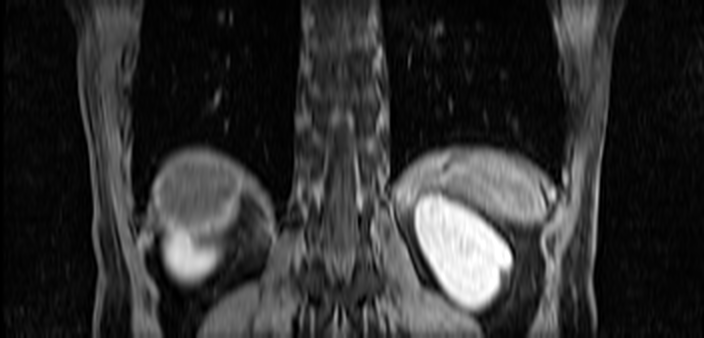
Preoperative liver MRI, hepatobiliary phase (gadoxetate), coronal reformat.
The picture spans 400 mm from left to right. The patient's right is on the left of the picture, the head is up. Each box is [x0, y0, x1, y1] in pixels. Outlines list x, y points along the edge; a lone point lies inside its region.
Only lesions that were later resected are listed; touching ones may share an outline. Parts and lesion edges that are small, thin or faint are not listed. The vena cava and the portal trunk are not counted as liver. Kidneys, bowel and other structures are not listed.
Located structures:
- Liver: [154, 148, 239, 274]
- Spleen: [448, 153, 539, 221]
- Focal liver lesion: [154, 148, 239, 237]; 53 mm across on this slice; hypointense relative to the liver